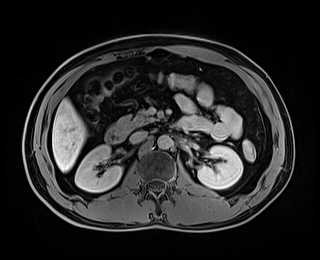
Gd-EOB-DTPA MRI, hepatobiliary phase, before liver resection, axial slice.
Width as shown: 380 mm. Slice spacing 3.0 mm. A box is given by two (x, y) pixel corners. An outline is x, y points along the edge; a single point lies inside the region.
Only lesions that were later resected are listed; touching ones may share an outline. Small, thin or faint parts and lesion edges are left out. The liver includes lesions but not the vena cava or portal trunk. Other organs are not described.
{"liver": "(52, 99)-(84, 170)", "right paraspinal muscle group": "(77, 194)-(155, 221)", "left paraspinal muscle group": "(162, 194)-(242, 223)"}